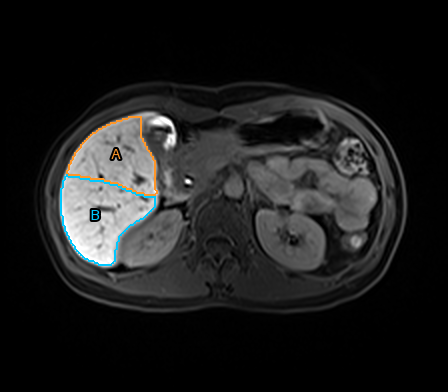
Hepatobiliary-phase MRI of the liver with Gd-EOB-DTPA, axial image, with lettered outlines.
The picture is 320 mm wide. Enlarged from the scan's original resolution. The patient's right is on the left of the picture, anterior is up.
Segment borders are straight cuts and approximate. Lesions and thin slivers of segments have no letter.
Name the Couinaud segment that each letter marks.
A: Couinaud segment V
B: Couinaud segment VI